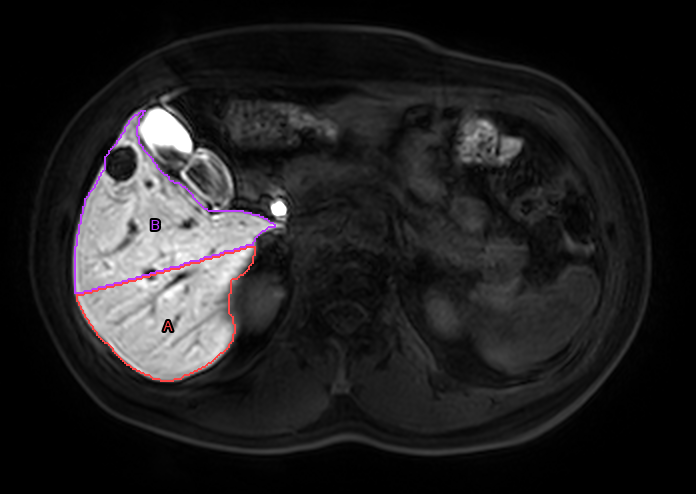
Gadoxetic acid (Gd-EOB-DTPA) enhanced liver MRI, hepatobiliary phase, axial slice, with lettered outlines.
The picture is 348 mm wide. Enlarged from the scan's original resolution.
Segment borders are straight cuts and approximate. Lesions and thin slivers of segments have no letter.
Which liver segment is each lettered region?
A: segment VI (right posterior section, inferior)
B: segment V (right anterior section, inferior)